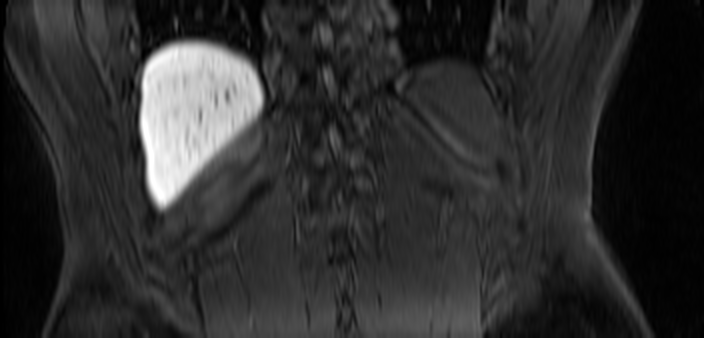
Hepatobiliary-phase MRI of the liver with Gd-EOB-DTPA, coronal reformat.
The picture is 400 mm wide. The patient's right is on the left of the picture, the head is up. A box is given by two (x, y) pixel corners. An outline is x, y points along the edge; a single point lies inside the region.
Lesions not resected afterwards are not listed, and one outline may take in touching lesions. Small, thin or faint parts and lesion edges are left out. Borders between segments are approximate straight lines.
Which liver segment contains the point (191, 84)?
S7.
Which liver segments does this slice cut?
S6 and S7.